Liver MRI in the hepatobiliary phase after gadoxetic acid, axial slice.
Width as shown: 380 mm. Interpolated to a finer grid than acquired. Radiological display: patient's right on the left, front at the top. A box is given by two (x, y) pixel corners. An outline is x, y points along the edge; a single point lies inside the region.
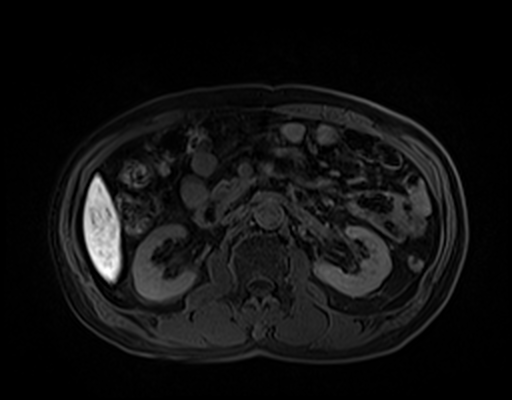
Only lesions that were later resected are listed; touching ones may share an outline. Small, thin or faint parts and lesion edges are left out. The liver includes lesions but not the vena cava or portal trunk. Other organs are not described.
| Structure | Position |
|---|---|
| liver | (84, 178)-(121, 279) |
| right paraspinal muscle group (erector spinae) | (158, 302)-(253, 347) |
| left paraspinal muscle group (erector spinae) | (268, 298)-(359, 347) |
No resected lesion lies on this slice.